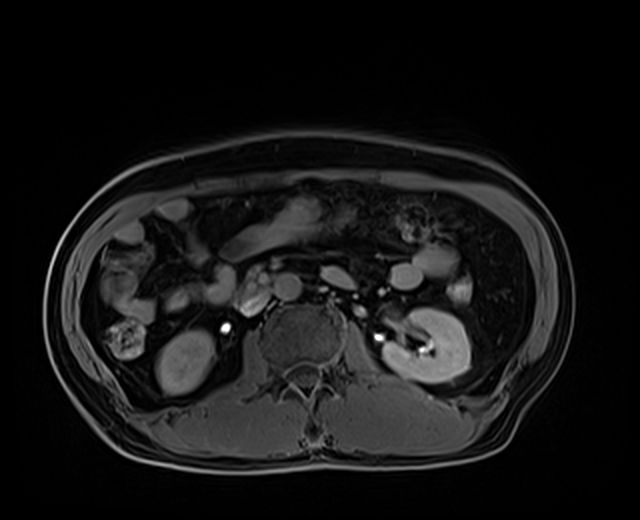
Hepatobiliary-phase MRI of the liver with Gd-EOB-DTPA, axial slice.
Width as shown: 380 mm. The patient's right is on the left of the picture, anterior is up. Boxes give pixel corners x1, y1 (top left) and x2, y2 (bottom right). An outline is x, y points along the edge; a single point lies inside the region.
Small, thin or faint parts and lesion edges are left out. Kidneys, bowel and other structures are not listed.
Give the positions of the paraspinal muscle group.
The right paraspinal muscle group is seen at outline 278,400 295,400 303,408 301,433 289,453 250,455 204,451 188,445 176,433 178,418 190,410 220,404 247,406. The left paraspinal muscle group lies at outline 352,386 403,386 447,408 461,424 461,433 449,447 441,449 399,453 332,449 318,427 318,404 330,396 341,396.